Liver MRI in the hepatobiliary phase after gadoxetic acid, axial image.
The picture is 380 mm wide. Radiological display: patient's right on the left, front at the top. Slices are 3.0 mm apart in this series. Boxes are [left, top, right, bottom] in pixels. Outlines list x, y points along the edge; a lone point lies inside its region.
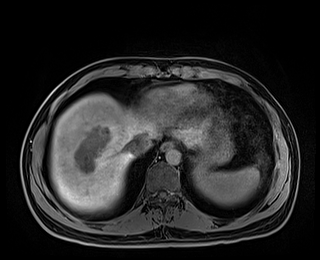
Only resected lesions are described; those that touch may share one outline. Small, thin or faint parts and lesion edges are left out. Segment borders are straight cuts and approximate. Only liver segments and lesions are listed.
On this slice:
- Couinaud segment II: outline 145,121 149,121 153,123 155,127 155,135 153,136 151,135 146,130 146,123 and outline 195,123 206,123 203,142 201,144 188,145 175,133
- Couinaud segment IV: outline 93,94 105,94 123,108 130,110 140,116 145,123 145,131 130,137 74,105 79,100
- Couinaud segment VII: outline 128,151 133,155 133,157 130,159 125,167 121,190 117,198 109,206 92,210 80,209 69,204 59,193 52,178 52,167
- Couinaud segment VIII: outline 73,105 131,138 125,144 127,151 52,166 51,154 56,124 59,118
- Lesion: outline 97,125 108,127 112,138 102,155 95,160 98,164 95,171 84,174 74,162 74,151 86,137 86,132; in Couinaud segment VIII, extending into Couinaud segment VII; measuring 64 mm on this slice; hypointense to the surrounding liver